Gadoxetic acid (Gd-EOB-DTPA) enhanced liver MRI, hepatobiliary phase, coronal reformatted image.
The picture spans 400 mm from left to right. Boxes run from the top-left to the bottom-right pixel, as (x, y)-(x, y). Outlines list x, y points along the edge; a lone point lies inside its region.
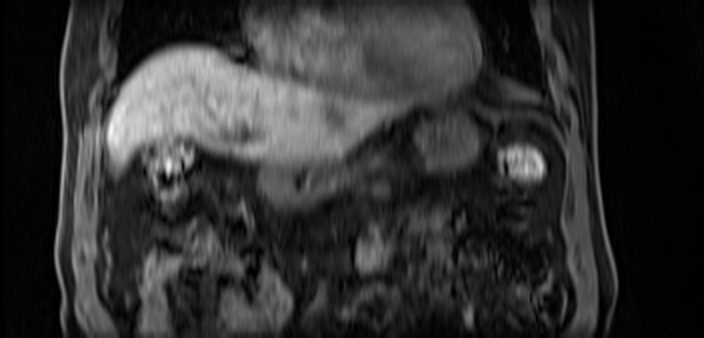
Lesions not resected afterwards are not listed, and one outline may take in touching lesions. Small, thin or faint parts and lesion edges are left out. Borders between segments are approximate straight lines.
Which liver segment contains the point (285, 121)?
Couinaud segment II.
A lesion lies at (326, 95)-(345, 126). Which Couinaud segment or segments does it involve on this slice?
Couinaud segment II.
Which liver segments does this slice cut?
Couinaud segments II, III, IV and VIII.
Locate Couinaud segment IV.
(108, 48)-(259, 158).
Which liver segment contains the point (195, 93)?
Couinaud segment IV.
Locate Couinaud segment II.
(250, 80)-(401, 153).